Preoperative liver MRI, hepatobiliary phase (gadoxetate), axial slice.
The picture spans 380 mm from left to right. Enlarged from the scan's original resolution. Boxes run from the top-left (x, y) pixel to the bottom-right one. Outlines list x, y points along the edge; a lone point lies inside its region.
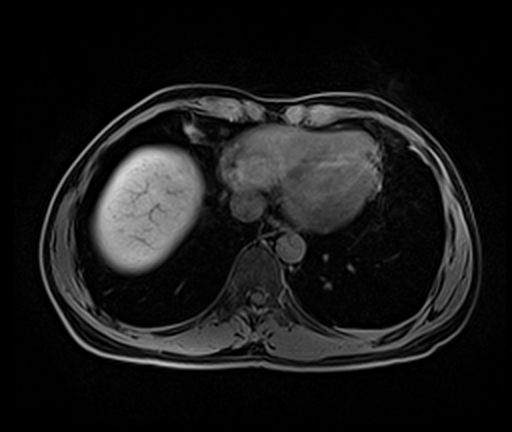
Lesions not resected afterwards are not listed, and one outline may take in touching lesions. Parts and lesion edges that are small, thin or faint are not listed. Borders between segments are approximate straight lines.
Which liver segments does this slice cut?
Segments 4, 7 and 8.
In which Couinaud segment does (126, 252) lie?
Segment 7.
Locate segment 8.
Outline 152,146 199,178 199,207 195,210 191,229 149,233 94,233 92,210 100,199 98,190 106,174 109,174 126,154 153,150.